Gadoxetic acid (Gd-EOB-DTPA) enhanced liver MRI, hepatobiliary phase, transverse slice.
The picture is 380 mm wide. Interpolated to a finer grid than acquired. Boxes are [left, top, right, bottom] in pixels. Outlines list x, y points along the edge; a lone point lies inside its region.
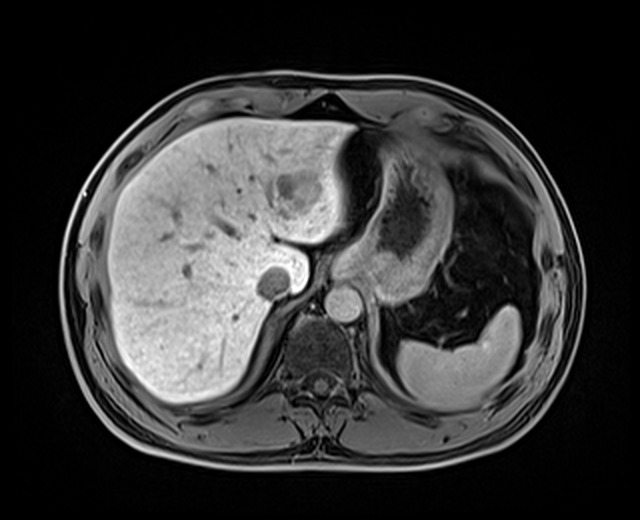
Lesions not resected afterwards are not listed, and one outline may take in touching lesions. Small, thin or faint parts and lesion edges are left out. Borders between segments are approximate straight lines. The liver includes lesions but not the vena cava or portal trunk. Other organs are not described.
The liver occupies outline 228,118 351,126 335,158 343,221 321,241 291,244 309,264 307,281 297,293 279,267 268,267 259,278 255,289 269,307 239,379 211,397 168,401 136,377 116,343 108,275 114,210 128,182 158,152 200,126. Spleen: outline 504,308 513,308 517,312 515,357 509,369 477,399 465,403 438,403 416,395 404,383 398,365 402,346 421,344 433,348 434,352 453,354 477,344 492,318. The liver lesion lies at outline 300,168 321,176 319,181 323,193 307,217 300,215 295,221 286,221 276,215 276,176 278,172 295,172, in segment 2, measuring 35 mm on this slice.